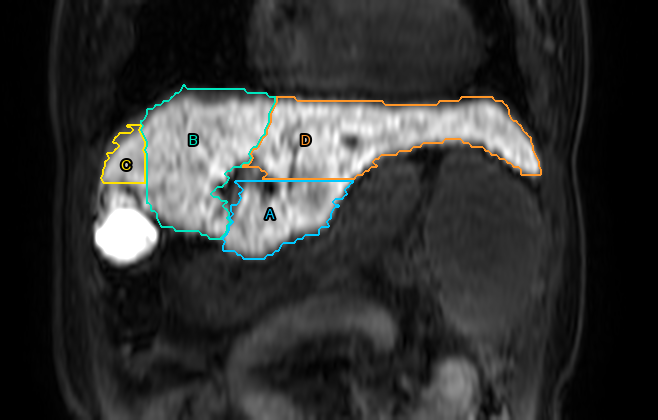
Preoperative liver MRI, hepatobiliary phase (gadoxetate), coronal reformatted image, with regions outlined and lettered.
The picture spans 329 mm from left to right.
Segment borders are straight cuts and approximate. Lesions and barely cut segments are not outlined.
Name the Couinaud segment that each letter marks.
A: segment III
B: segment IV
C: segment VIII
D: segment II